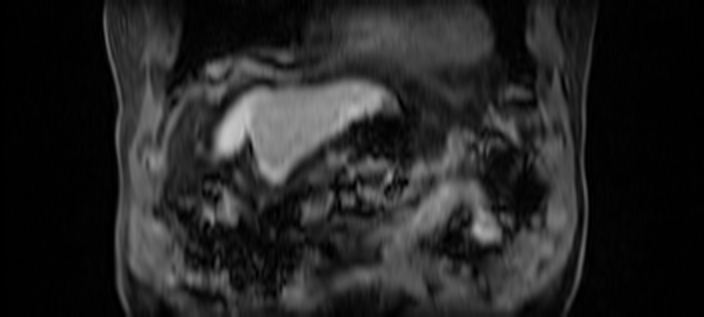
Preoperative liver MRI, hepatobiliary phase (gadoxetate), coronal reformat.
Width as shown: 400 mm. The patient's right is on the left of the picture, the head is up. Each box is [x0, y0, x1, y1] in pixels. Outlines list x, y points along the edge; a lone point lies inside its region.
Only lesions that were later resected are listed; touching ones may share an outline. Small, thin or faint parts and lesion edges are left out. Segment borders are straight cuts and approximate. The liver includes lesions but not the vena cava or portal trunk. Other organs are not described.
The liver lies at outline 339,79 366,79 369,85 379,85 383,99 374,110 353,115 332,136 327,136 303,157 297,157 282,179 267,179 260,172 250,131 237,144 233,157 218,157 220,128 243,95 248,95 251,90 308,90 310,85 336,85.
No lesion that was later resected is cut by this slice.